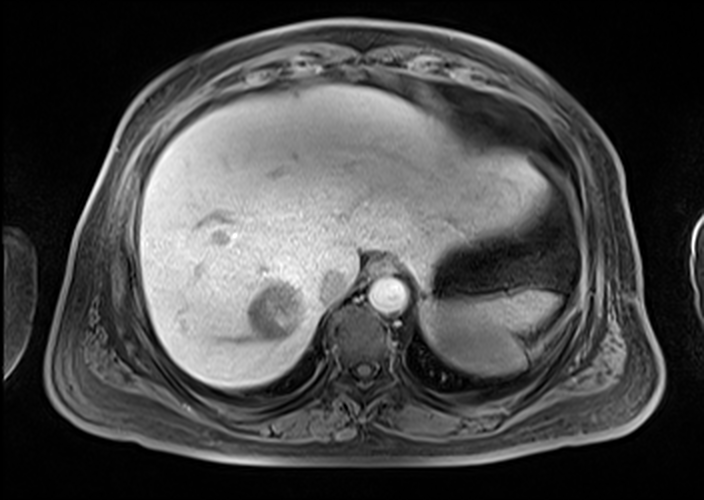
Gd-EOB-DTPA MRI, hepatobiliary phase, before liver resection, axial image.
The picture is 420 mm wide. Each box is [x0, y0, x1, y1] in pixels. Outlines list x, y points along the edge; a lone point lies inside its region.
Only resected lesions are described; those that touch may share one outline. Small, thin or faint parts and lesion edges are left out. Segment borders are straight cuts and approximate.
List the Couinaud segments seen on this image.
Segments I, II, IV, VII and VIII.
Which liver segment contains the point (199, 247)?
Segment VIII.
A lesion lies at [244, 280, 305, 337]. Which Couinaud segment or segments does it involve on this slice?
Segment VII, extending into segment VIII.
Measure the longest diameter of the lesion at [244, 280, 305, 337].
About 40 mm.
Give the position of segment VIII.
Outline 160,154 206,184 225,192 264,220 273,222 320,256 325,256 325,263 319,270 319,293 148,311 140,265 140,220 144,192.
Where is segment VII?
[150, 294, 321, 385].